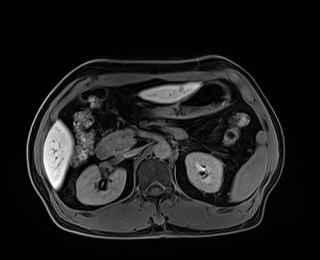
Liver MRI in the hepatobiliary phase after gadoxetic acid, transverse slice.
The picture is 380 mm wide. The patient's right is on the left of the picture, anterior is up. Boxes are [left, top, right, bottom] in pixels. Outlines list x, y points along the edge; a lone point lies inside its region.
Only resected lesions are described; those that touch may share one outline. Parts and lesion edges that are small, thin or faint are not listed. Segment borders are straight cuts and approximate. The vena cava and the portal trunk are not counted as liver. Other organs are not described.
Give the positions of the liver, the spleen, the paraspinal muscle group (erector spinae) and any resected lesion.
The liver is seen at outline 58,118 63,121 73,137 74,152 71,157 70,164 65,172 62,185 55,189 49,182 45,172 44,144 52,125 and outline 196,80 199,81 201,83 201,85 188,95 174,102 152,101 141,98 138,95 138,93 140,91 144,91 153,87 158,87 162,85 187,84 194,82. Spleen: outline 260,146 264,148 265,151 265,165 259,182 247,196 241,199 233,199 231,193 235,176 238,174 239,170 251,159 and outline 260,132 263,132 264,133 264,135 265,136 265,140 262,142 258,141 257,140 257,136. Right paraspinal muscle group (erector spinae): outline 133,201 137,202 140,206 148,205 153,210 152,218 147,220 147,227 137,228 134,230 110,230 86,225 75,218 76,215 93,217 104,211 125,206. Left paraspinal muscle group (erector spinae): outline 166,199 178,200 206,212 218,214 239,212 240,216 234,222 220,226 178,226 170,224 159,213 159,208.
No resected lesion lies on this slice.